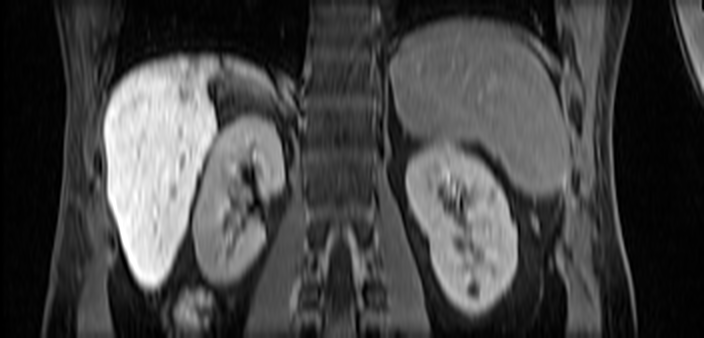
Gd-EOB-DTPA MRI, hepatobiliary phase, before liver resection, coronal reformat.
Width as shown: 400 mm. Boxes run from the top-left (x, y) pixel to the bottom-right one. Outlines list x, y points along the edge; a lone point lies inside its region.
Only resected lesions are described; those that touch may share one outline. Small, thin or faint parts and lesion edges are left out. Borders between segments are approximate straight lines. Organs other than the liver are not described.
{"S6": "(153, 161)", "S7": "(167, 86)"}